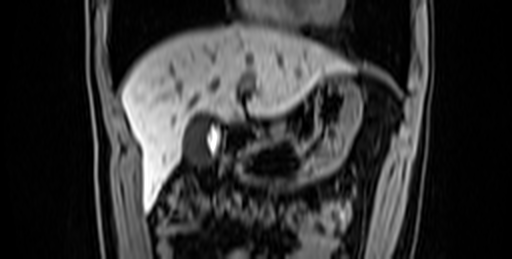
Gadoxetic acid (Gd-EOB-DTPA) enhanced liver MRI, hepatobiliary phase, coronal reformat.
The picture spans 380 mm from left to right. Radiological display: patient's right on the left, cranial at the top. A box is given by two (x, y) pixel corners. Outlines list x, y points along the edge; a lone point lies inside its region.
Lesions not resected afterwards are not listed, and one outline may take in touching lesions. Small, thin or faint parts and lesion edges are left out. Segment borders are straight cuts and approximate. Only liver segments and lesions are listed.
On this slice:
- Segment II: outline (249, 24) (262, 24) (264, 28) (280, 28) (282, 32) (292, 32) (294, 36) (302, 36) (304, 40) (314, 40) (317, 45) (323, 45) (337, 57) (343, 57) (351, 65) (351, 71) (250, 72) (246, 55) (246, 29)
- Segment III: outline (254, 73) (327, 73) (327, 75) (319, 76) (295, 104) (291, 108) (287, 108) (285, 112) (275, 112) (273, 116) (258, 116) (256, 112) (250, 112) (248, 108) (248, 102) (256, 87)
- Segment IV: outline (229, 24) (247, 25) (245, 55) (249, 72) (245, 72) (235, 86) (241, 116) (224, 120) (222, 116) (206, 108) (204, 90) (208, 87) (208, 29) (227, 28)
- Segment V: outline (123, 93) (205, 94) (205, 108) (189, 118) (181, 138) (181, 156) (161, 183) (149, 209) (144, 209) (142, 146) (136, 134) (132, 132) (124, 108)
- Segment VIII: outline (195, 28) (207, 29) (207, 87) (203, 92) (124, 92) (124, 86) (134, 65) (148, 49) (154, 49) (161, 40) (169, 40) (179, 32) (193, 32)
No lesion that was later resected is cut by this slice.